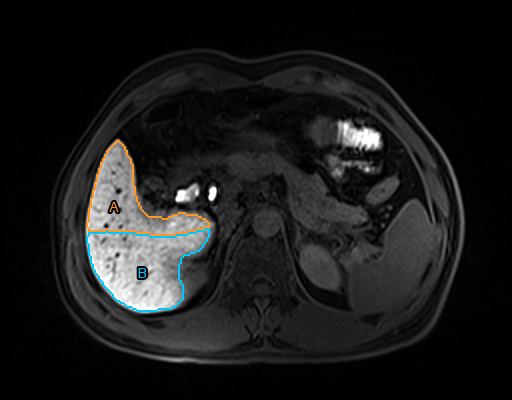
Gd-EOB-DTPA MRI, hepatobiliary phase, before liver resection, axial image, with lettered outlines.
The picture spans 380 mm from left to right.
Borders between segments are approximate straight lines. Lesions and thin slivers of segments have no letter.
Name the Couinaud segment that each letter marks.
A: segment V
B: segment VI